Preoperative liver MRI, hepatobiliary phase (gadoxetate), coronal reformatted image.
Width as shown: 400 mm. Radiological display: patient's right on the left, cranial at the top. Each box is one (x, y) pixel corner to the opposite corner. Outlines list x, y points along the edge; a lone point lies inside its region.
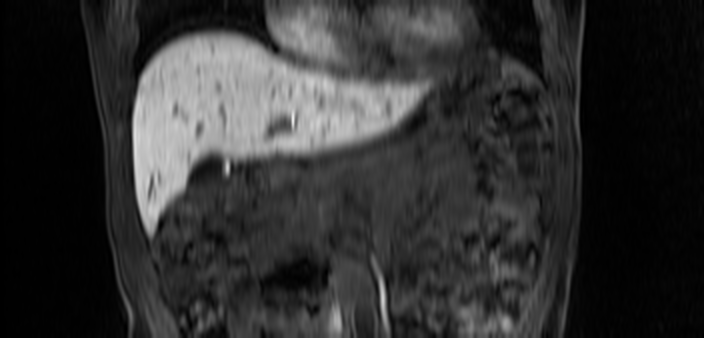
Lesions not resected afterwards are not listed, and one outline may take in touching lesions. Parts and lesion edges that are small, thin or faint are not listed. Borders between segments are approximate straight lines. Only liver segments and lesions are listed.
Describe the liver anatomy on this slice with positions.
Segment 2: (294, 79) to (427, 126). Segment 3: outline 293,126 387,127 387,130 378,142 364,142 362,147 313,147 310,152 274,152 278,143 286,141. Segment 4 occupies outline 214,32 248,37 289,69 321,75 311,85 309,109 273,152 237,152 235,157 207,152 202,157 208,138 202,126 190,122 204,114 198,104 202,85 216,77. Segment 5 occupies (132, 137) to (207, 237). Segment 8 lies at outline 187,32 213,32 211,72 215,77 201,85 201,98 197,104 203,107 203,114 189,122 191,127 202,127 205,136 132,136 132,107 138,93 138,75 158,48 175,37 184,37.
No lesion that was later resected is cut by this slice.